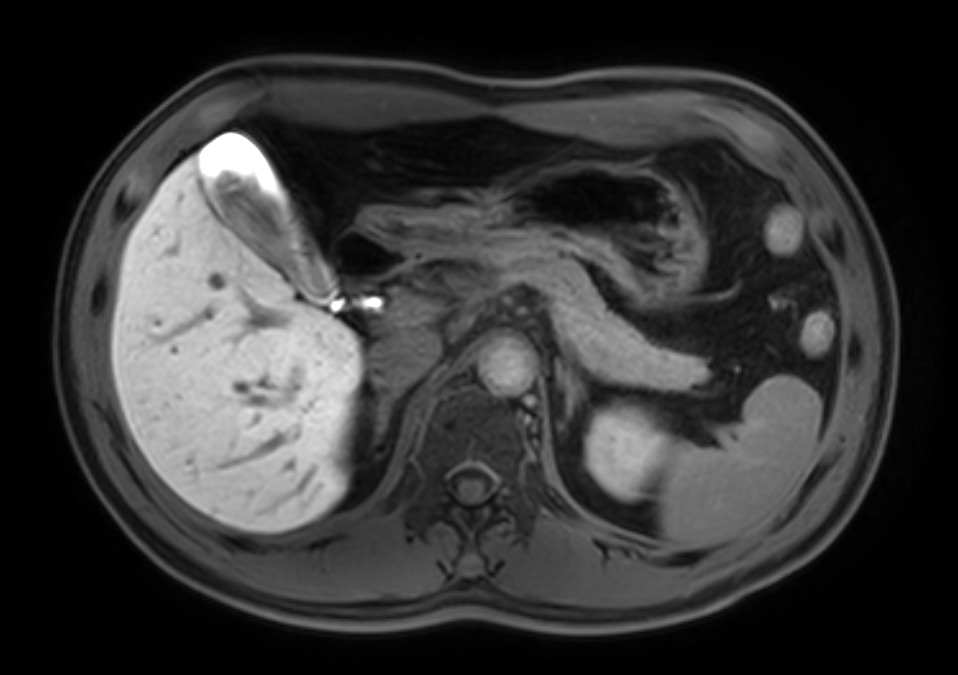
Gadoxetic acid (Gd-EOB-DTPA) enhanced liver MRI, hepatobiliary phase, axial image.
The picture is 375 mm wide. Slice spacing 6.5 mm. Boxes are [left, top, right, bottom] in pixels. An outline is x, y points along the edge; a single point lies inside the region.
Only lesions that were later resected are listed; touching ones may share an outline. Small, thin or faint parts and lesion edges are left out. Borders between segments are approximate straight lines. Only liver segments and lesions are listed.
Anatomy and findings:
- S5: (197, 311)
- S6: (266, 460)
No lesion that was later resected is cut by this slice.